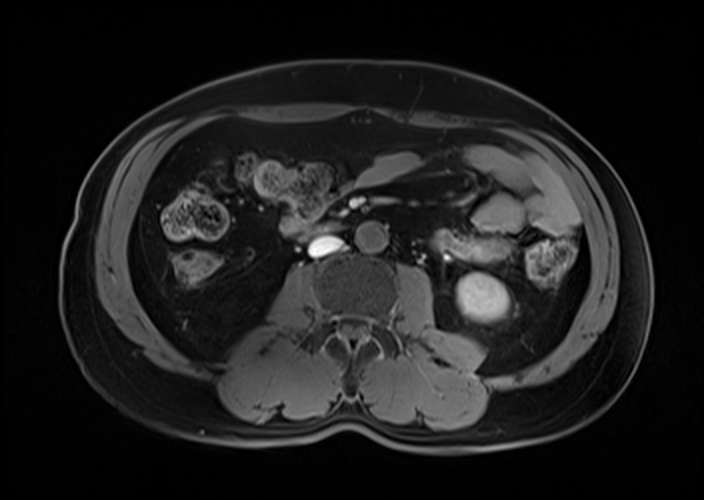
Gadoxetic acid (Gd-EOB-DTPA) enhanced liver MRI, hepatobiliary phase, axial slice.
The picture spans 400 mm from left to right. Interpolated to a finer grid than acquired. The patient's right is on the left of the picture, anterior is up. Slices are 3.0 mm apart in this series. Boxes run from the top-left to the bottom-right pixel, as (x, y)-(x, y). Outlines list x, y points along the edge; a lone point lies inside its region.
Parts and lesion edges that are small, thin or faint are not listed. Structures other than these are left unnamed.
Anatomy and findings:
- Right back muscle group (paraspinal): outline (276, 336) (289, 338) (290, 350) (308, 354) (321, 352) (329, 356) (339, 370) (337, 389) (319, 413) (290, 415) (284, 409) (284, 400) (278, 399) (265, 419) (244, 419) (234, 413) (222, 397) (220, 378) (230, 366) (259, 358)
- Left back muscle group (paraspinal): outline (408, 344) (427, 352) (434, 366) (467, 374) (479, 384) (481, 411) (469, 427) (426, 427) (419, 411) (405, 421) (392, 421) (370, 409) (360, 391) (364, 364) (376, 356) (393, 358) (396, 352) (415, 360)